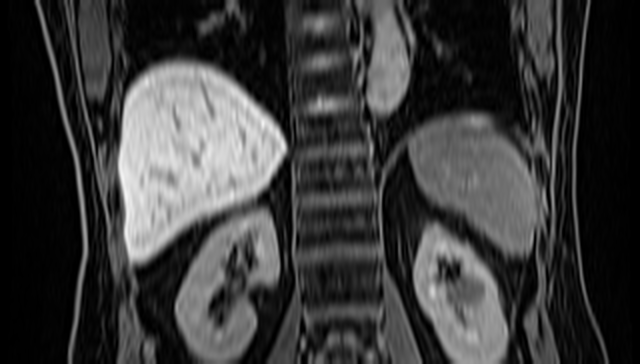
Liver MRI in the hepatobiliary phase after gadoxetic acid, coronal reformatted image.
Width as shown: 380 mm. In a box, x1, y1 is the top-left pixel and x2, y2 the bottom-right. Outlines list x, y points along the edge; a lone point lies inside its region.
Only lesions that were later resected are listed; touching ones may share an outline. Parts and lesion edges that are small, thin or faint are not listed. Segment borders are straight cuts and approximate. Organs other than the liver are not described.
{"segment VI (right posterior section, inferior)": "outline 120,172 271,172 271,175 267,185 248,201 237,201 234,206 223,206 220,211 213,211 211,216 191,221 146,262 131,262 124,236 126,208", "segment VII (right posterior section, superior)": "outline 159,61 202,61 205,66 212,66 234,81 279,127 285,150 275,170 120,171 126,97 134,82"}
No resected lesion lies on this slice.